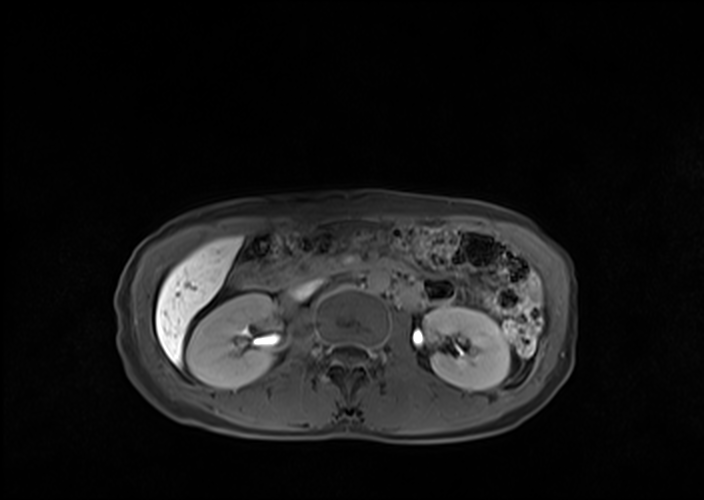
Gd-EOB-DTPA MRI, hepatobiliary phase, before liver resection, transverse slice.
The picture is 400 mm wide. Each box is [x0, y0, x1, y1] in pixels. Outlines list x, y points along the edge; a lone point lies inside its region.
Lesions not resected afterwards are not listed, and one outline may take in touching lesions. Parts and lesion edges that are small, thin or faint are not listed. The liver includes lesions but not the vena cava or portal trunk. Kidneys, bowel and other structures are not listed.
The liver is seen at outline 218,238 241,238 241,245 217,293 189,320 181,342 181,365 174,365 156,331 156,306 162,284 196,248. The right back muscle group (paraspinal) occupies outline 292,374 309,376 312,392 318,378 325,378 337,388 339,405 329,421 317,425 264,425 232,417 212,403 214,390 261,386. Left back muscle group (paraspinal): outline 388,378 406,386 423,386 460,396 481,396 487,400 487,411 475,421 429,431 388,431 370,427 364,423 354,396 366,386 377,386 383,396.
This slice passes through no resected lesion.